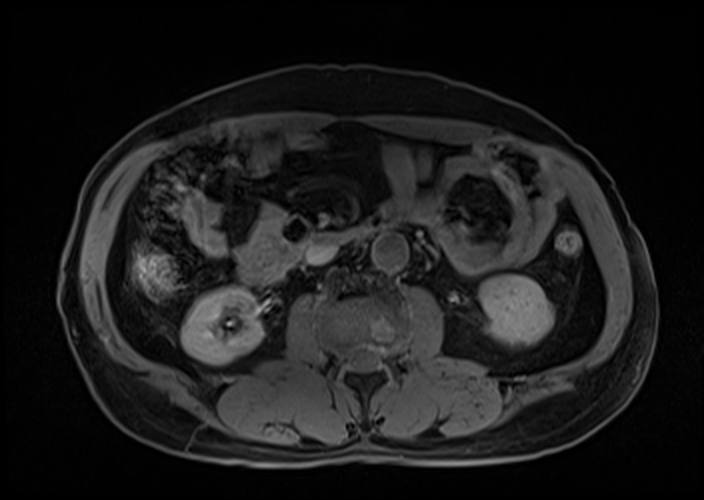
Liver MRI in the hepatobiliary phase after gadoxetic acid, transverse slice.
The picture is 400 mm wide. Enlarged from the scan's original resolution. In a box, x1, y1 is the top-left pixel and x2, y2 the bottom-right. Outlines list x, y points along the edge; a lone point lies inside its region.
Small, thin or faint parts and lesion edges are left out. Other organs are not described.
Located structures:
- Right paraspinal muscle group (erector spinae): x1=220 y1=378 x2=359 y2=443
- Left paraspinal muscle group (erector spinae): x1=374 y1=378 x2=503 y2=439